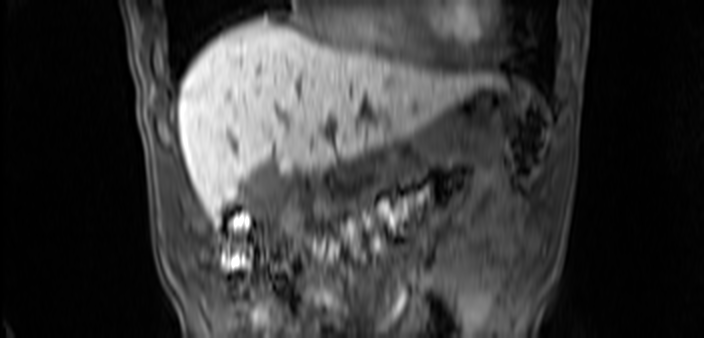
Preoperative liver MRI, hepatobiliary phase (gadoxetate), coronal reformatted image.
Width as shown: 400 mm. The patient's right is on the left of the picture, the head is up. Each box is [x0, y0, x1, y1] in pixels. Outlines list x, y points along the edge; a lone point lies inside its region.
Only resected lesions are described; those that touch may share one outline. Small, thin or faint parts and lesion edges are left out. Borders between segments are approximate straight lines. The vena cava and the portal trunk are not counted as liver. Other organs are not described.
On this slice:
- Liver: outline 255,16 294,26 325,48 357,48 387,63 455,74 494,69 505,83 473,89 414,136 361,152 354,163 341,163 336,153 324,173 279,173 274,153 264,168 245,170 239,199 219,212 215,226 186,172 174,101 180,75 204,43
No lesion that was later resected is cut by this slice.